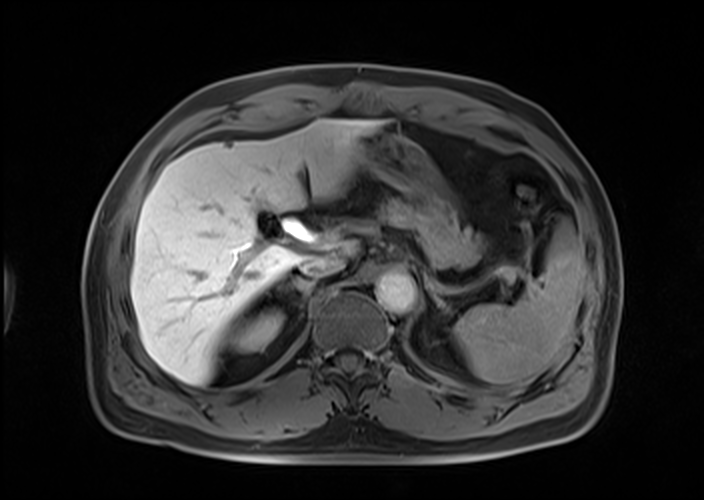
Gadoxetic acid (Gd-EOB-DTPA) enhanced liver MRI, hepatobiliary phase, axial image.
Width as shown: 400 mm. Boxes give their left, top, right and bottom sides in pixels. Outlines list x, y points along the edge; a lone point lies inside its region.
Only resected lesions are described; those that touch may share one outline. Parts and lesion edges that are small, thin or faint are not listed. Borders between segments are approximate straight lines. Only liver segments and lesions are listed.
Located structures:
- Segment I: (350, 248)
- Segment III: outline (316, 120) (389, 120) (369, 137) (359, 138) (359, 157) (351, 175) (341, 191) (327, 201) (314, 201) (310, 174) (296, 139) (296, 130)
- Segment IV: outline (288, 132) (295, 134) (305, 162) (305, 169) (299, 170) (299, 183) (307, 198) (305, 209) (254, 213) (194, 153) (196, 146) (212, 142) (273, 140)
- Segment VII: outline (134, 268) (281, 275) (254, 293) (225, 322) (215, 344) (211, 377) (203, 387) (194, 387) (172, 377) (144, 349) (138, 335) (138, 316) (130, 297) (130, 270)
- Segment VIII: outline (184, 152) (193, 152) (231, 188) (253, 210) (257, 231) (272, 246) (293, 252) (299, 263) (283, 273) (166, 271) (157, 267) (134, 267) (136, 228) (142, 204) (160, 172)
This slice passes through no resected lesion.